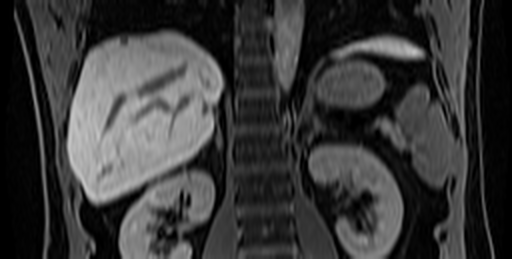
Gadoxetic acid (Gd-EOB-DTPA) enhanced liver MRI, hepatobiliary phase, coronal reformat.
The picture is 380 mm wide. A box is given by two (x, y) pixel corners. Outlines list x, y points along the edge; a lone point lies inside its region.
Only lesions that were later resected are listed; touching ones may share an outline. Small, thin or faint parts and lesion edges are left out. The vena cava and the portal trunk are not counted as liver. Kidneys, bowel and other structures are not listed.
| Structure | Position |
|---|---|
| liver | (68, 32)-(221, 201) and (334, 36)-(421, 60) |
| spleen | (398, 85)-(451, 189) |